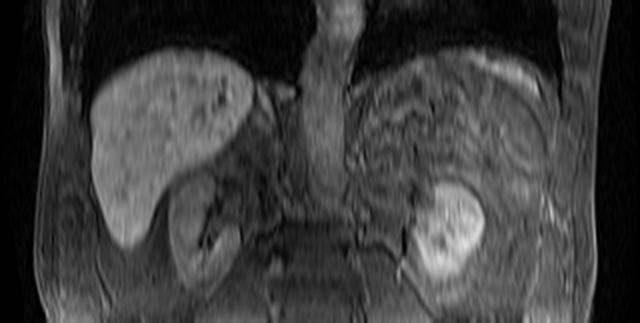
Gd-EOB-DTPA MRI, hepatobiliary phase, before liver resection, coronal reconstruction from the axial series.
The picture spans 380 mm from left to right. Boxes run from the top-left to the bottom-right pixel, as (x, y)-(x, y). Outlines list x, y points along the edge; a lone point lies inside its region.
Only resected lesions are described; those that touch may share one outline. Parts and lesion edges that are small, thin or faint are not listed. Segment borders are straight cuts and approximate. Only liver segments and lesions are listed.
Couinaud segment II is seen at (498, 63). Couinaud segment VI occupies (92, 106)-(247, 246). Couinaud segment VII is seen at (96, 45)-(251, 105). Hepatic lesion: (172, 45)-(203, 65), located in Couinaud segment VII, measuring 19 mm on this slice, hypointense relative to the liver.